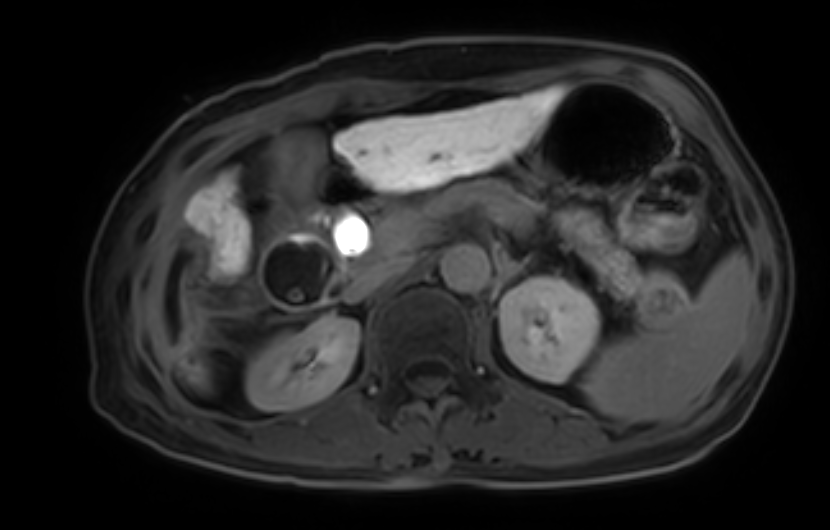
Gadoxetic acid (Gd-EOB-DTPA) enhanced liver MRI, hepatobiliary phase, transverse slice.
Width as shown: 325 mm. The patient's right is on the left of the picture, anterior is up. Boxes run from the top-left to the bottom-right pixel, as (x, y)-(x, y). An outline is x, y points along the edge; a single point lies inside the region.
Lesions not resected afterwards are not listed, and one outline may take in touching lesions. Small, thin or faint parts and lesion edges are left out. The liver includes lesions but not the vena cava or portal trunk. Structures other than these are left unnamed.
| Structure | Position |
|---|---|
| liver | point (214, 204) and outline (550, 89) (557, 89) (560, 97) (522, 146) (491, 166) (431, 185) (378, 187) (335, 147) (339, 134) (368, 121) (461, 110) |
| spleen | outline (735, 252) (748, 265) (751, 306) (730, 360) (683, 406) (660, 414) (599, 410) (587, 394) (587, 376) (603, 349) (625, 345) (642, 333) (672, 330) (696, 305) (711, 271) |
| right paraspinal muscle group | (350, 438) |
| left paraspinal muscle group | outline (507, 398) (555, 426) (563, 419) (588, 422) (608, 442) (580, 457) (541, 463) (504, 463) (498, 455) (488, 461) (483, 447) (451, 450) (443, 434) (448, 420) (468, 411) (471, 427) (494, 423) (492, 410) |
| focal liver lesion | outline (181, 218) (210, 240) (212, 254) (192, 285) (197, 337) (191, 349) (166, 369) (155, 354) (149, 331) (150, 280) (161, 242); 60 mm across on this slice; hypointense to the surrounding liver |